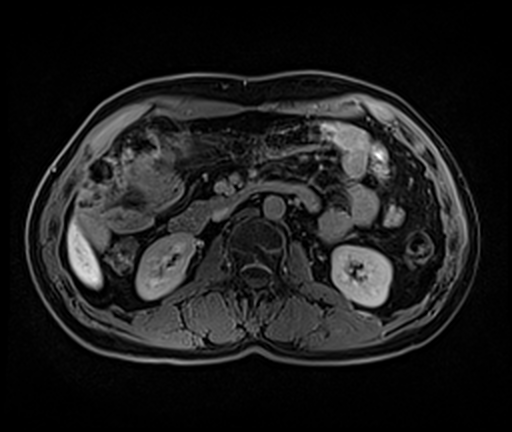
Gadoxetic acid (Gd-EOB-DTPA) enhanced liver MRI, hepatobiliary phase, axial image.
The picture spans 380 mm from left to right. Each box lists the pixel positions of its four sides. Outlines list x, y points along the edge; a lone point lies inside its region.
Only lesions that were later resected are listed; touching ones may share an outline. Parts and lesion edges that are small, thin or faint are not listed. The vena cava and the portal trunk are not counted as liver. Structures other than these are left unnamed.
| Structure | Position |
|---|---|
| liver | outline (72, 222) (81, 232) (97, 262) (101, 281) (95, 287) (86, 283) (72, 267) (70, 250) (68, 249) (68, 230) |
| right back muscle group (paraspinal) | outline (212, 292) (245, 302) (245, 315) (237, 326) (241, 330) (239, 337) (229, 341) (202, 337) (193, 343) (178, 345) (150, 339) (136, 331) (138, 316) (172, 306) (185, 330) (188, 320) (182, 304) |
| left back muscle group (paraspinal) | outline (290, 298) (303, 300) (324, 312) (339, 310) (375, 320) (377, 333) (331, 347) (308, 347) (299, 339) (266, 337) (266, 324) (258, 317) (258, 304) (263, 300) (266, 306) (273, 306) (278, 300) (285, 302) |
No resected lesion lies on this slice.